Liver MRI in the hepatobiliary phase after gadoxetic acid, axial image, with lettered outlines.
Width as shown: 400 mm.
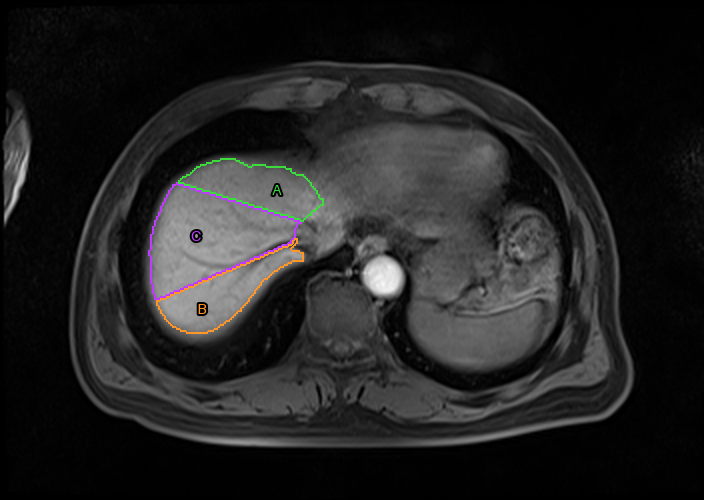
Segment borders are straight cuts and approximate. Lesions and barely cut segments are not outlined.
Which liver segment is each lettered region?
A: segment 4
B: segment 7
C: segment 8